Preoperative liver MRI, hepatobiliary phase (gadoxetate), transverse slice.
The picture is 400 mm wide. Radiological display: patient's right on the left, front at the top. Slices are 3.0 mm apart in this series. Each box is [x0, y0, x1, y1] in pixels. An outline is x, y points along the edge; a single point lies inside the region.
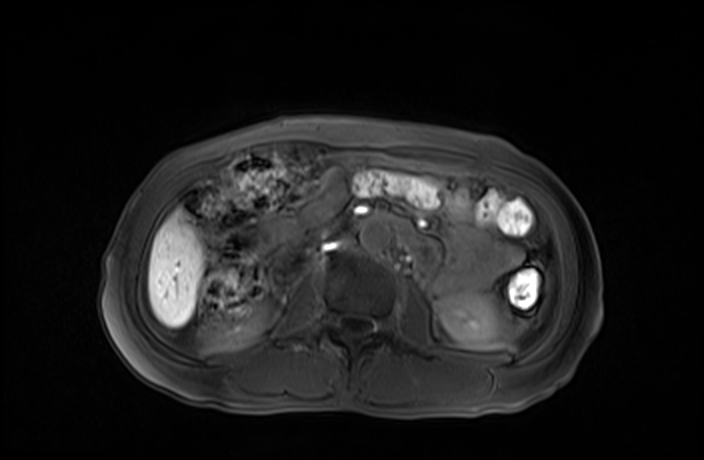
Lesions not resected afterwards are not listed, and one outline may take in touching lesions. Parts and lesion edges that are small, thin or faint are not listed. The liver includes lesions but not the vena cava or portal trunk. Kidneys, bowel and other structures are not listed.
The liver is seen at [150, 210, 201, 327]. The right paraspinal muscle group is seen at (270, 372). The left paraspinal muscle group is seen at [358, 354, 491, 401].
No resected lesion lies on this slice.